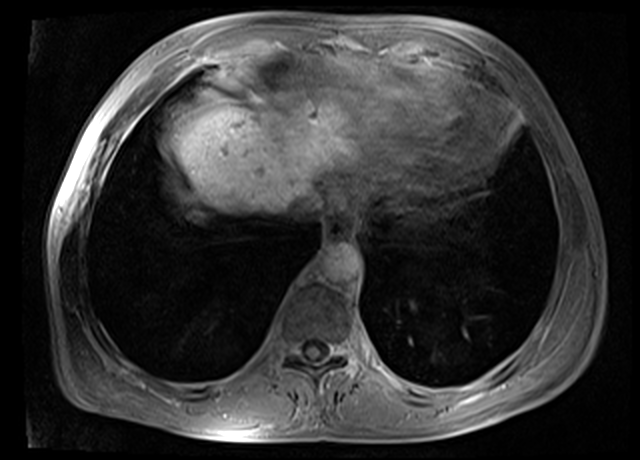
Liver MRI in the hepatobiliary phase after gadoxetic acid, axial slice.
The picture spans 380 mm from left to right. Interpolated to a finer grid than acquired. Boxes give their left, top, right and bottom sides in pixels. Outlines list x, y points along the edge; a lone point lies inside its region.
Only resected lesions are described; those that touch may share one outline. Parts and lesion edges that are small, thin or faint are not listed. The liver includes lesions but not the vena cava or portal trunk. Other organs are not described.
{"liver": "outline (328, 104) (337, 106) (347, 116) (351, 135) (359, 146) (359, 157) (355, 161) (316, 171) (303, 193) (294, 195) (277, 209) (226, 211) (216, 207) (215, 223) (184, 223) (184, 204) (208, 203) (192, 193) (192, 184) (174, 149) (176, 130) (184, 120) (222, 106) (243, 108) (252, 114) (287, 114) (304, 106)", "hepatic lesion": "outline (188, 202) (203, 202) (215, 208) (217, 212) (215, 223) (211, 225) (188, 225) (184, 223) (182, 208); longest diameter 22 mm here; hypointense relative to the liver"}